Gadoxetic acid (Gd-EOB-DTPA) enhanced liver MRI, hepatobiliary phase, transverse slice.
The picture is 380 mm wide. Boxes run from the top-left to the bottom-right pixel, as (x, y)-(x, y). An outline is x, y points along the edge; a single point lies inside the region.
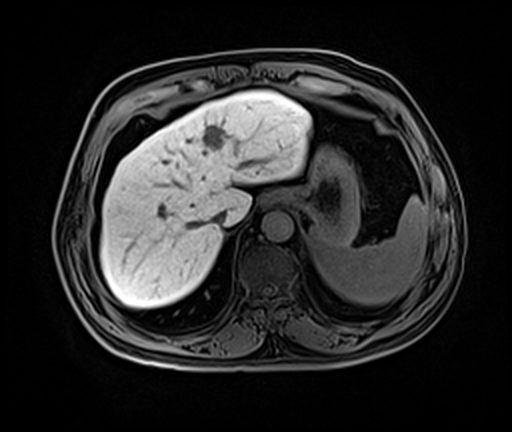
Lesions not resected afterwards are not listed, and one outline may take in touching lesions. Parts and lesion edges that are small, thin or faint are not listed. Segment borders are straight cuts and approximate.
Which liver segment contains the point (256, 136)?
Segment II.
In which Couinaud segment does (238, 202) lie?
Segment I.
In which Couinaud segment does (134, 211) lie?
Segment VIII.
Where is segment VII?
Outline (208, 222) (217, 224) (221, 243) (211, 271) (195, 289) (175, 301) (157, 305) (130, 305) (120, 301) (110, 291) (100, 265) (100, 256).
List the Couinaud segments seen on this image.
Segments I, II, IV, VII and VIII.
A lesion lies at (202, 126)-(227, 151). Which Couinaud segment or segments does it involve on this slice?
Segment II.
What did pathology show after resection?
Intrahepatic cholangiocarcinoma.